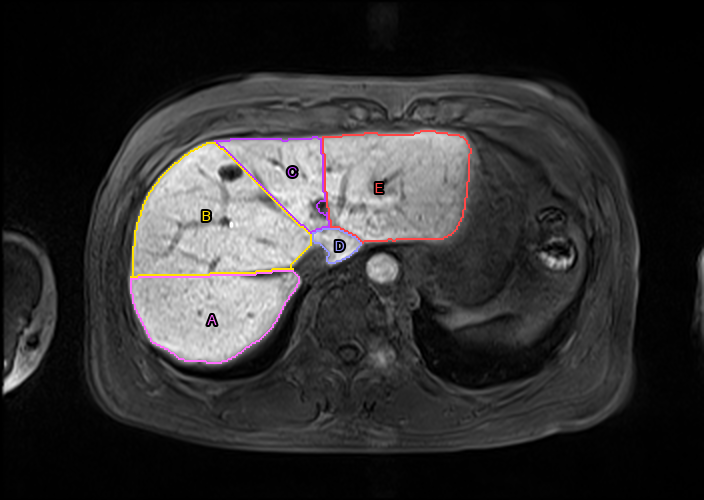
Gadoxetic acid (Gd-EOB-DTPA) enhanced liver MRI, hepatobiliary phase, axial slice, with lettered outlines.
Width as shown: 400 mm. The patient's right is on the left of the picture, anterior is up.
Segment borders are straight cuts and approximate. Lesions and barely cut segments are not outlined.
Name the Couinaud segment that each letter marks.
A: segment 7
B: segment 8
C: segment 4
D: segment 1
E: segment 2